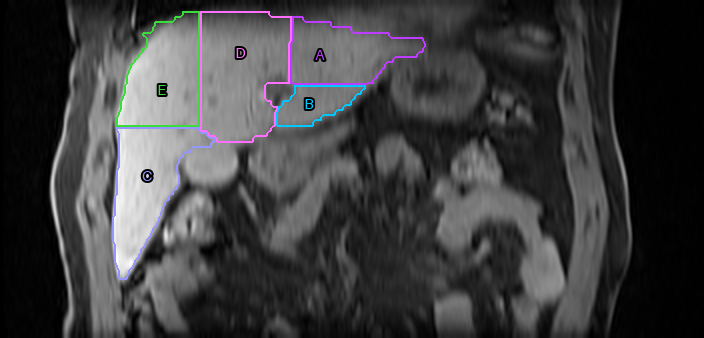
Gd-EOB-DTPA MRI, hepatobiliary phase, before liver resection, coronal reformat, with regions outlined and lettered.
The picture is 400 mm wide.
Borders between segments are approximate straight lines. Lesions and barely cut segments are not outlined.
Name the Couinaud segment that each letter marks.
A: segment II
B: segment III
C: segment V
D: segment IV
E: segment VIII